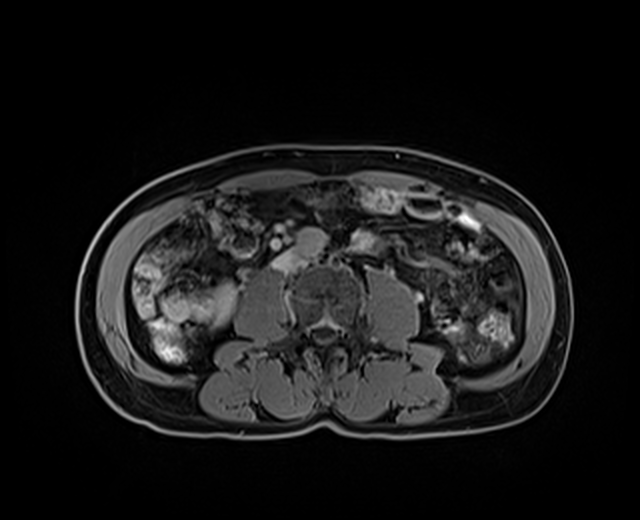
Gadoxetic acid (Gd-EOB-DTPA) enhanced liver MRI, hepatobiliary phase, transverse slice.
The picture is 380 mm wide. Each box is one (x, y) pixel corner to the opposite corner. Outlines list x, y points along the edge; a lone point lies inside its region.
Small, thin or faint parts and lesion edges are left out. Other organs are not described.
The right paraspinal muscle group is seen at outline 262,362 279,362 283,375 288,378 293,378 298,370 307,372 315,384 315,407 295,417 282,417 258,399 249,404 253,419 236,421 210,413 202,405 200,392 210,378 251,370. Left paraspinal muscle group: outline 388,360 407,362 412,374 437,376 447,390 447,405 443,413 417,423 398,423 398,414 391,407 369,419 350,419 342,415 334,393 338,372 345,368 363,378 368,364.